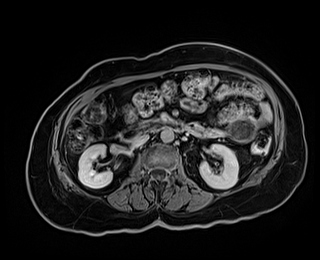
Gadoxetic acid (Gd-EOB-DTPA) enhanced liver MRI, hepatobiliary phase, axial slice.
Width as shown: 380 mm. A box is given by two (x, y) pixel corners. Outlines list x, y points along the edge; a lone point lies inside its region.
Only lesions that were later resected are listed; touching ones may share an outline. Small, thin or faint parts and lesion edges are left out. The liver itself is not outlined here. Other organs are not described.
Right paraspinal musculature: outline (135, 184) (137, 186) (147, 187) (153, 192) (153, 199) (148, 202) (146, 209) (137, 209) (131, 206) (130, 210) (123, 210) (111, 205) (107, 199) (109, 194) (127, 188) (131, 190) (132, 186). The left paraspinal musculature is seen at outline (174, 187) (185, 187) (189, 191) (209, 193) (212, 194) (213, 197) (205, 206) (195, 210) (187, 210) (186, 204) (183, 204) (176, 210) (168, 210) (165, 207) (166, 204) (162, 199) (162, 194) (164, 190).